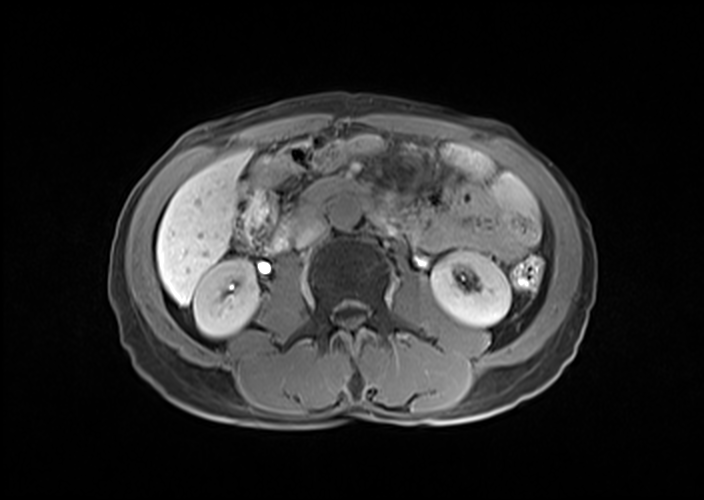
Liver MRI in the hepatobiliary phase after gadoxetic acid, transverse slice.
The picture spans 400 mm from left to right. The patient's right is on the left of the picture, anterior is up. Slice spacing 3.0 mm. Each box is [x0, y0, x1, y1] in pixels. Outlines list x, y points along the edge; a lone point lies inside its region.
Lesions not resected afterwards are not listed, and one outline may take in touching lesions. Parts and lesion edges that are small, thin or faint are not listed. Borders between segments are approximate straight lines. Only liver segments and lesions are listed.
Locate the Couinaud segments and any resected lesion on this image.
Segment V lies at (198, 225). Segment VI lies at (181, 282).
No lesion that was later resected is cut by this slice.